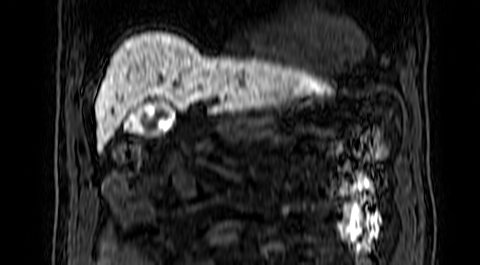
Liver MRI in the hepatobiliary phase after gadoxetic acid, coronal reconstruction from the axial series.
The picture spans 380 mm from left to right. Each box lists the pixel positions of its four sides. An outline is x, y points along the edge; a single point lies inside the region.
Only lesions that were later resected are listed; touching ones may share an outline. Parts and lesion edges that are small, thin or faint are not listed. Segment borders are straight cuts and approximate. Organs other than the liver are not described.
S2 lies at (221, 74). S3: (228, 101). S4 is seen at (173, 71). S5 lies at (110, 110). S8: (123, 76).